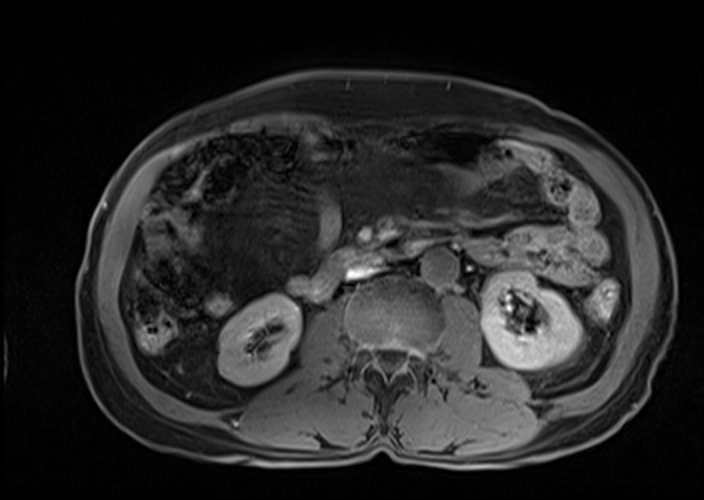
Gadoxetic acid (Gd-EOB-DTPA) enhanced liver MRI, hepatobiliary phase, transverse slice.
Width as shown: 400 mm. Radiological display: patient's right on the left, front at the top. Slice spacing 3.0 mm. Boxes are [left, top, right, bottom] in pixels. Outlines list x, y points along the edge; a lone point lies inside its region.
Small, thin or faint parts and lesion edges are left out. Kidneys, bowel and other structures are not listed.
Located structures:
- Right paraspinal musculature: outline 316,378 327,380 318,390 329,390 336,384 359,384 369,396 369,423 359,443 353,447 338,447 316,437 321,449 304,451 277,445 264,447 240,433 240,416 268,398 293,392
- Left paraspinal musculature: outline 438,372 468,390 523,402 531,415 539,418 539,429 527,439 490,447 487,453 452,453 451,443 437,449 400,445 390,425 394,400 408,388 421,390